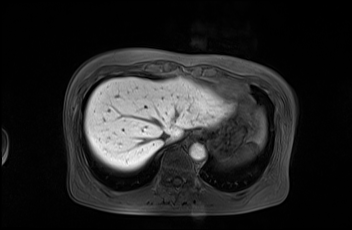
Gd-EOB-DTPA MRI, hepatobiliary phase, before liver resection, axial slice.
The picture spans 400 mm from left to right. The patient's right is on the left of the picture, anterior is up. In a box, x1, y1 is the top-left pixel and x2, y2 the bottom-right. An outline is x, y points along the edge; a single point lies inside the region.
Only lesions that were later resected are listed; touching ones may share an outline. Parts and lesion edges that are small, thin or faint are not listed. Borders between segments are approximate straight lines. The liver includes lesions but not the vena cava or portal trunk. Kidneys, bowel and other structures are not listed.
{"liver": "outline 119,77 134,77 153,82 183,78 207,88 222,100 231,104 233,109 228,115 208,127 184,128 182,136 171,143 165,142 170,136 163,130 158,137 162,142 161,146 144,164 131,170 117,169 98,159 91,149 85,132 85,116 88,103 95,90 105,82", "spleen": "outline 246,147 249,147 252,149 251,155 250,155 248,157 246,157 245,159 234,160 234,158 236,158 238,156 239,156 242,150 243,150"}
This slice passes through no resected lesion.